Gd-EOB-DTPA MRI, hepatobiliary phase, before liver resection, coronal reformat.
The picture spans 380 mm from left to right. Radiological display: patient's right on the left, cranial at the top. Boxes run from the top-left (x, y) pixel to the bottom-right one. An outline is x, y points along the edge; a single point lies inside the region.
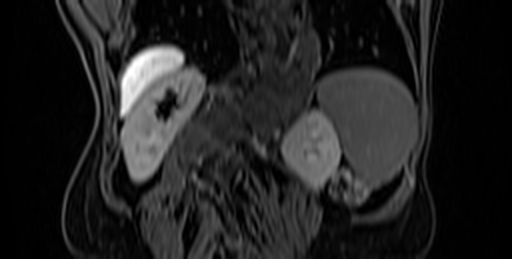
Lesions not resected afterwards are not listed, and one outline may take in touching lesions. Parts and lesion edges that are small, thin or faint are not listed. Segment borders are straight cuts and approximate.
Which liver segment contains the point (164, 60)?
S7.
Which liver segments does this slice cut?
S7.